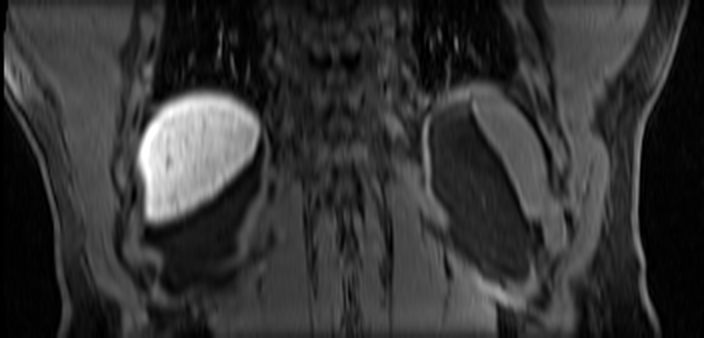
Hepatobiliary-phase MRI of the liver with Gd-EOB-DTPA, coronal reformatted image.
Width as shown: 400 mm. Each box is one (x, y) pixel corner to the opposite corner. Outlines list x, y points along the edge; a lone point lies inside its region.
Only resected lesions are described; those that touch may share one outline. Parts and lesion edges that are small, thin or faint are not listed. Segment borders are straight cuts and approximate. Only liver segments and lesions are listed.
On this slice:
- Segment VI: outline 153,116 254,116 259,128 257,151 212,200 203,200 190,216 180,216 178,221 147,221 136,154 140,138 146,135
- Segment VII: outline 199,90 214,90 217,95 232,95 235,100 241,101 243,109 250,111 251,115 156,115 157,111 164,111 170,106 173,100 184,100 187,95 196,95